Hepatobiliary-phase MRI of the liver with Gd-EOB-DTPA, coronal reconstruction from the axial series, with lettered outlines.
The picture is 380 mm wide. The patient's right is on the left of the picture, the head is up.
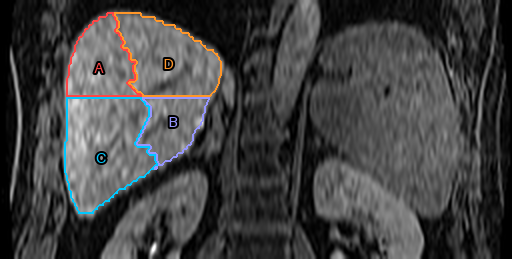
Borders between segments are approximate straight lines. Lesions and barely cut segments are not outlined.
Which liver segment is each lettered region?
A: segment VIII (right anterior section, superior)
B: segment VI (right posterior section, inferior)
C: segment V (right anterior section, inferior)
D: segment VII (right posterior section, superior)